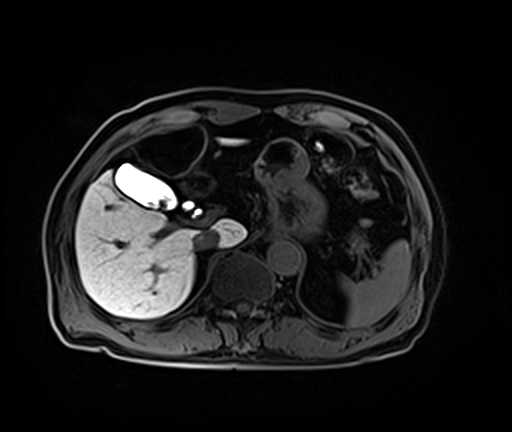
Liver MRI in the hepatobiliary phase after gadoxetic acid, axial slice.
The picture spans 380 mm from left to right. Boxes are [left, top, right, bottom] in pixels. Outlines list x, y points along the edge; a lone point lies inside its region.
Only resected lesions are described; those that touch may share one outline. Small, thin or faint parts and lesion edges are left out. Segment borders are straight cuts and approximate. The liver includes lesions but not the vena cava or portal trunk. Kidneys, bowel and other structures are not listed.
{"liver": "[76, 172, 193, 317] and [212, 218, 247, 247]", "spleen": "outline 398,240 403,240 407,244 409,256 409,281 405,293 369,325 354,327 350,323 352,290 380,273 388,250"}